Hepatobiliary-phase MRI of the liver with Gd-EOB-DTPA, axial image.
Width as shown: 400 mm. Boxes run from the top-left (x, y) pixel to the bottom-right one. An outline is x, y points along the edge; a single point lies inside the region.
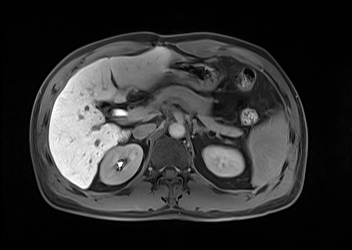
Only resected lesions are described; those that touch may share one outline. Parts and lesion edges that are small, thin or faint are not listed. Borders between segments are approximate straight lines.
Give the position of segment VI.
(49, 138) to (118, 188).
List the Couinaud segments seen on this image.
Segments III, IV, V and VI.
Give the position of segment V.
Outline 73,76 102,100 96,101 96,108 104,117 103,120 105,122 112,123 122,130 120,137 49,138 50,119 54,103.
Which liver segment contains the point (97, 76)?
Segment IV.